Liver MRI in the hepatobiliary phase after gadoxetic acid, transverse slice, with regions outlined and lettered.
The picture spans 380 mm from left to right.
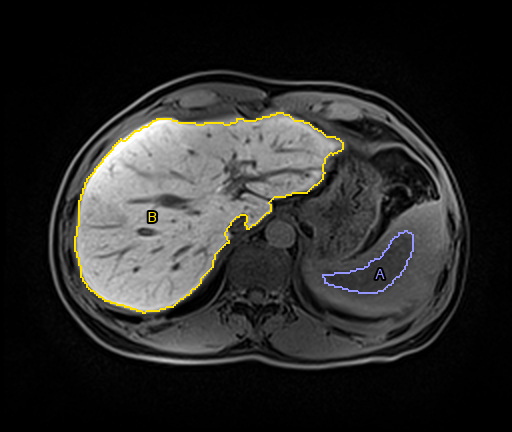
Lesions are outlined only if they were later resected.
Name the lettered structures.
A: spleen
B: liver